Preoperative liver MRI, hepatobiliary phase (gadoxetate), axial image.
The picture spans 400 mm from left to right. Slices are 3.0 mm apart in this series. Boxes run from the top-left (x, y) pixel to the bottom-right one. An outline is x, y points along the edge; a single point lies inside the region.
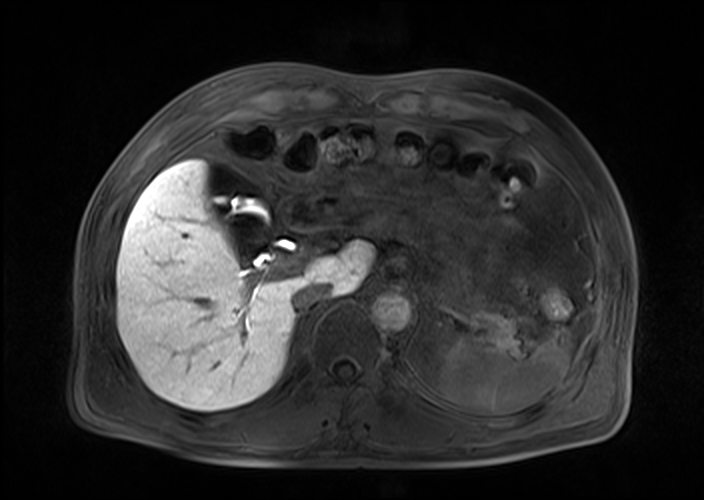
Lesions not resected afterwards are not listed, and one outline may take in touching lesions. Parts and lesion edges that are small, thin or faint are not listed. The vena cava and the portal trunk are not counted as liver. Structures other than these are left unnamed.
{"liver": "outline 186,162 201,162 205,168 205,211 223,234 244,284 299,280 316,260 337,256 354,240 373,248 367,273 353,291 332,295 331,283 308,283 291,294 293,321 275,381 257,397 223,409 192,409 158,395 140,375 118,329 116,268 128,218 162,172", "spleen": "outline 462,342 477,342 486,354 506,362 527,362 536,350 555,348 561,350 565,363 555,385 535,401 515,409 496,409 493,403 464,401 446,385 444,366 450,350"}